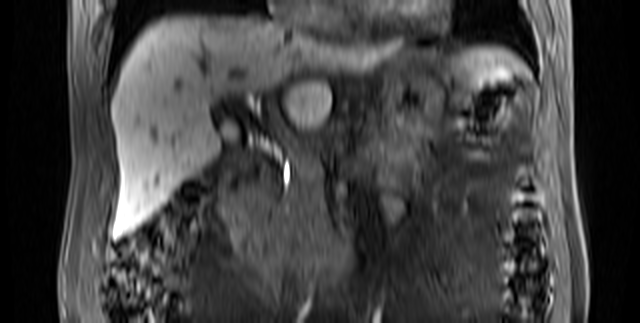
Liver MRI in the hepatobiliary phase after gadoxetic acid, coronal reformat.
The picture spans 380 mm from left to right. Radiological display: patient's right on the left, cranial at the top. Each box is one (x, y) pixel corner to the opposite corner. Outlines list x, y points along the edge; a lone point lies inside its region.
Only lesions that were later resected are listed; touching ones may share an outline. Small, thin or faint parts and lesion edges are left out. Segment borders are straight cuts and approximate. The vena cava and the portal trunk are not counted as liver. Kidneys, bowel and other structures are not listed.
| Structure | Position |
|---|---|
| liver | outline 183,10 193,15 266,20 269,25 308,35 310,40 322,40 324,45 394,45 395,54 372,70 292,70 266,90 243,90 240,95 211,100 209,119 219,137 217,155 198,171 184,176 134,231 113,236 120,200 120,162 112,102 120,71 132,46 153,20 180,15 and box (284, 76) to (331, 125) |